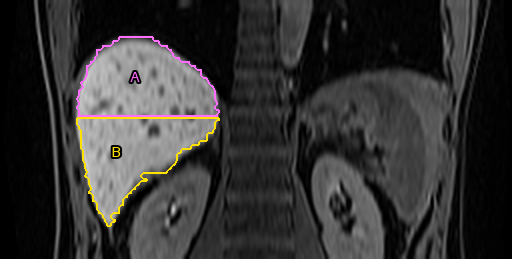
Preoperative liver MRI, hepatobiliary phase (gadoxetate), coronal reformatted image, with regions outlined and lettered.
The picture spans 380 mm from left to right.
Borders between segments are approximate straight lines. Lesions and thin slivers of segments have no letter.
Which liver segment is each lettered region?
A: S7
B: S6